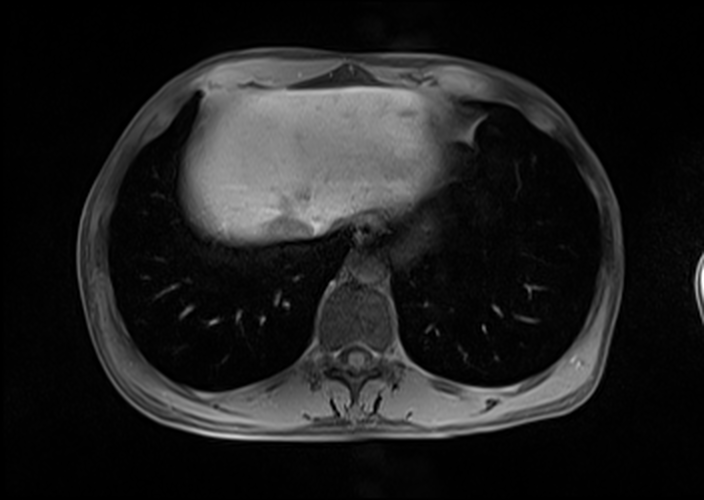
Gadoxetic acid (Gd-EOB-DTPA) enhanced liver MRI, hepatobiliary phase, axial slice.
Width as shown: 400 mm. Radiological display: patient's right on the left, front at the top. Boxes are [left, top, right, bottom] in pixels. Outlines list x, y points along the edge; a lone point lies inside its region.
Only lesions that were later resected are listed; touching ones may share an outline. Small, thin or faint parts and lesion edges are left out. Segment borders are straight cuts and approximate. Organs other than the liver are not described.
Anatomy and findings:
- Couinaud segment I: outline 306,212 311,212 316,216 329,216 331,218 331,223 327,227 324,227 321,231 312,233 310,226 305,221 300,219 300,214 305,214
- Couinaud segment II: outline 362,86 407,90 419,98 419,125 429,150 423,179 413,191 393,203 337,217 316,215 310,211 308,90
- Couinaud segment IV: outline 296,90 307,90 309,146 309,211 300,213 299,217 284,201 244,101 262,94
- Couinaud segment VIII: outline 240,102 247,106 283,201 289,208 271,222 265,235 251,241 218,235 200,217 192,185 194,150 208,134 214,133 216,124 224,119 226,112
No lesion that was later resected is cut by this slice.